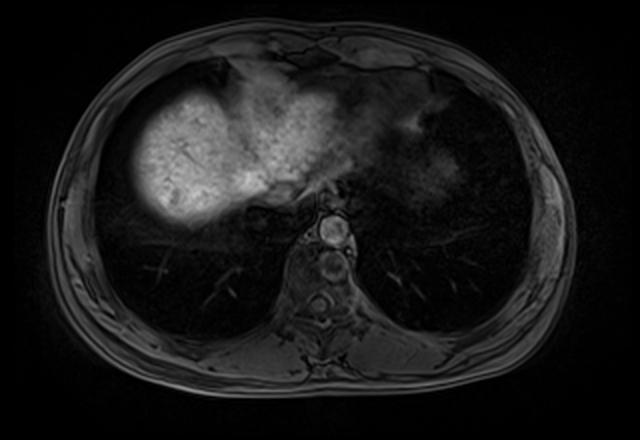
Liver MRI in the hepatobiliary phase after gadoxetic acid, transverse slice.
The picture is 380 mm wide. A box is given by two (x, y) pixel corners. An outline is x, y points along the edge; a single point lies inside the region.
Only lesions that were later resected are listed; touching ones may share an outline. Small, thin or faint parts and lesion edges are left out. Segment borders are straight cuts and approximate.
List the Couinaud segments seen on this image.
Segments 2, 4, 7 and 8.
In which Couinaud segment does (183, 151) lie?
Segment 8.